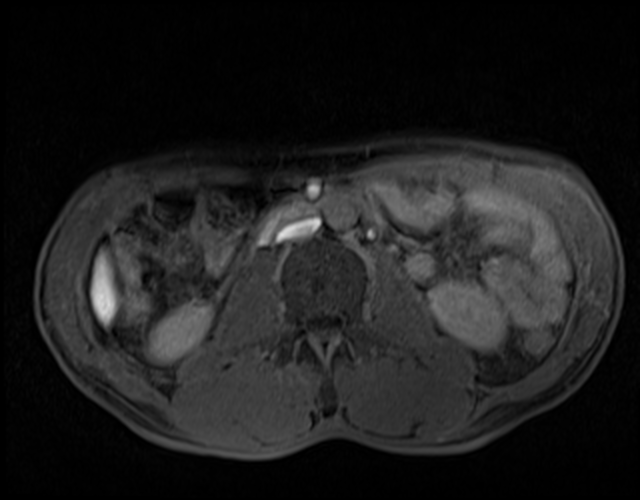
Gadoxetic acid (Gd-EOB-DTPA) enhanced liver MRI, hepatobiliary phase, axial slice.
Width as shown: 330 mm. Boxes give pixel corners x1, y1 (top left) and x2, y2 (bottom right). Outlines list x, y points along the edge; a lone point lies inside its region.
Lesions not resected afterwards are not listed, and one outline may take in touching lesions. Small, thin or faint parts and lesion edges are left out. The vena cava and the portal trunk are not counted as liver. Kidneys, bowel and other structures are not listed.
{"liver": "outline 104,244 111,256 113,281 115,282 115,311 113,319 107,325 98,319 96,310 90,301 94,262 100,246", "right paraspinal muscle group": "(251, 399)", "left paraspinal muscle group": "outline 384,356 396,362 409,360 428,372 455,380 471,402 469,419 451,429 421,437 416,435 417,425 405,435 390,435 352,421 342,405 336,376 351,368 356,360 367,362"}